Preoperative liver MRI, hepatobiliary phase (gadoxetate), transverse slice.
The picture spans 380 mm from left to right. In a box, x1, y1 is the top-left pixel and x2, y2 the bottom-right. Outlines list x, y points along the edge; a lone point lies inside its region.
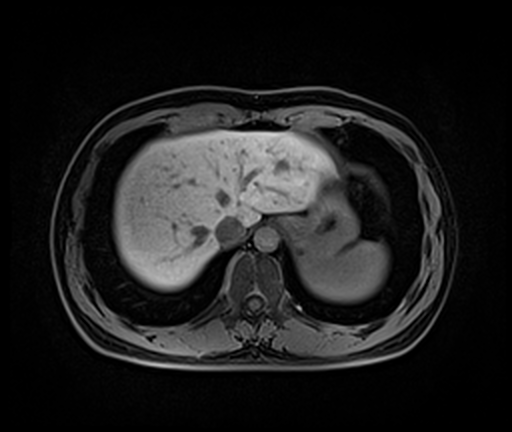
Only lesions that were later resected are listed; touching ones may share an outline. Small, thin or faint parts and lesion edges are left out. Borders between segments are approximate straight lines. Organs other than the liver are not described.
{"Couinaud segment I": "outline 238,204 245,204 246,206 257,210 261,214 259,219 253,225 248,225 247,227 242,225 235,217 232,217 228,213 232,206 237,206", "Couinaud segment II": "outline 236,132 291,132 323,150 333,164 333,173 317,186 315,197 303,209 260,213 257,209 240,203 242,180", "Couinaud segment IV": "outline 216,130 235,132 241,195 239,203 229,209 222,205 206,180 176,143 178,138 184,136", "Couinaud segment VII": "outline 134,226 211,230 217,240 217,249 187,283 179,287 156,287 140,279 128,267 120,253 116,228", "Couinaud segment VIII": "outline 156,140 175,140 221,205 229,210 229,215 226,215 213,231 137,225 116,227 114,210 120,178 138,152", "liver lesion": "outline 278,160 287,160 289,162 289,169 282,169 281,171 274,173 274,164; lying in Couinaud segment II; measuring 14 mm on this slice; hypointense relative to the liver"}